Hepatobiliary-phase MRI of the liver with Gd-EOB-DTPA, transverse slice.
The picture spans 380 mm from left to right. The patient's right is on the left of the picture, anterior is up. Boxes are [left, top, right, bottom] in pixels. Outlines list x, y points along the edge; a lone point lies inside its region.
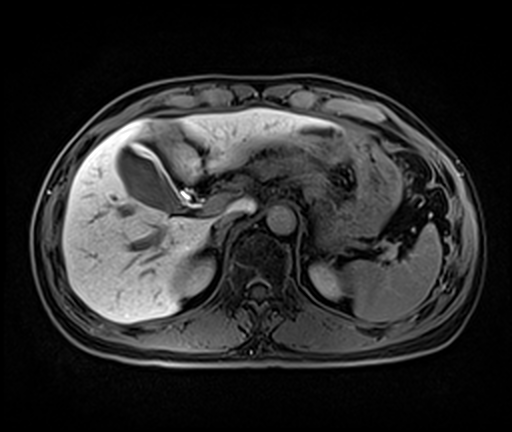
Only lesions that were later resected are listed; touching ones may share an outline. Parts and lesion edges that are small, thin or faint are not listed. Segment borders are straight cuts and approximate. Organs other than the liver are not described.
Couinaud segment I: outline 240,198 251,198 255,202 255,209 251,213 248,213 247,211 230,211 228,209 230,204. Couinaud segment III: outline 250,108 289,112 315,118 321,123 300,127 283,139 260,143 248,149 239,161 231,165 212,167 212,150 186,131 182,118 198,114 231,114. Couinaud segment IV occupies outline 138,120 181,120 185,134 183,145 201,156 201,175 195,181 186,183 170,165 164,150 153,139 141,135 124,143 117,153 112,153 102,145 102,142 114,132. Couinaud segment V lies at outline 100,144 115,154 117,175 134,200 170,218 211,220 209,229 205,233 152,245 160,239 159,235 154,235 141,242 147,247 66,265 62,234 72,182 84,160. Couinaud segment VI: outline 206,232 205,241 179,264 173,276 171,287 177,300 177,309 169,315 140,319 131,323 114,321 94,311 70,285 66,266 75,266.